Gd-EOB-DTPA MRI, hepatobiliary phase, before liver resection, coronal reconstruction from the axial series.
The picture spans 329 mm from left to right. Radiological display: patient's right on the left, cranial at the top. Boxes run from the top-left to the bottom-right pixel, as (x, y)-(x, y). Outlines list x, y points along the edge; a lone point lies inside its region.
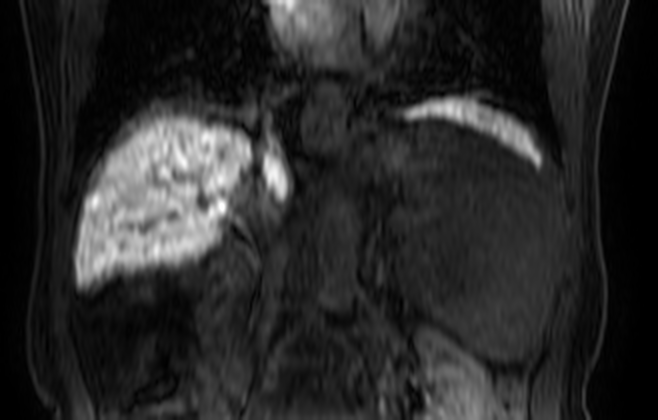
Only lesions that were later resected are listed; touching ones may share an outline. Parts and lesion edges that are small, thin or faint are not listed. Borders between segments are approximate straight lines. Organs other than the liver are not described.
Segment I: outline (274, 133) (283, 142) (269, 150) (273, 156) (283, 157) (287, 165) (283, 174) (291, 181) (287, 185) (289, 190) (283, 193) (289, 197) (284, 203) (276, 202) (276, 193) (262, 178) (266, 174) (262, 161) (268, 146) (264, 137). Segment II: outline (433, 96) (492, 96) (481, 102) (504, 108) (529, 129) (531, 138) (539, 145) (541, 166) (535, 167) (512, 147) (501, 143) (496, 135) (479, 131) (478, 123) (461, 123) (452, 115) (404, 114) (412, 110) (407, 104) (418, 104). Segment V occupies outline (90, 184) (185, 184) (185, 267) (123, 267) (111, 277) (110, 283) (99, 285) (100, 291) (77, 291) (74, 285) (78, 282) (78, 269) (72, 265) (78, 258) (76, 237) (82, 205) (92, 194) (88, 190). Segment VI lies at outline (186, 184) (231, 184) (241, 189) (227, 193) (227, 210) (231, 214) (217, 225) (225, 229) (221, 233) (223, 238) (217, 239) (195, 261) (196, 267) (186, 267). Segment VII: outline (186, 104) (212, 104) (219, 112) (261, 117) (215, 117) (233, 132) (249, 133) (243, 137) (249, 145) (249, 170) (239, 171) (234, 183) (186, 183). Segment VIII is seen at outline (153, 104) (185, 104) (185, 183) (89, 183) (90, 173) (102, 162) (100, 157) (106, 154) (108, 145) (122, 140) (121, 132) (132, 130) (135, 112) (150, 112).
No resected lesion lies on this slice.